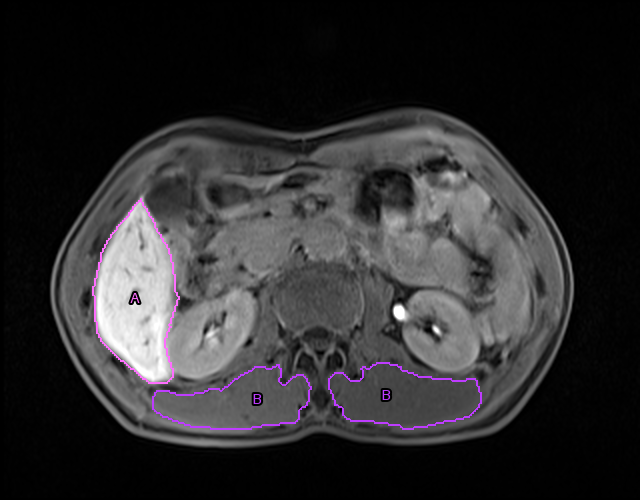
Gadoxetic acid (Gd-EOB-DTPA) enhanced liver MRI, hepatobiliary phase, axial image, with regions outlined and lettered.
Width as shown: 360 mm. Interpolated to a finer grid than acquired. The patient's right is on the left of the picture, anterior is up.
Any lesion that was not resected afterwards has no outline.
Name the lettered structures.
A: liver
B: paraspinal muscle group